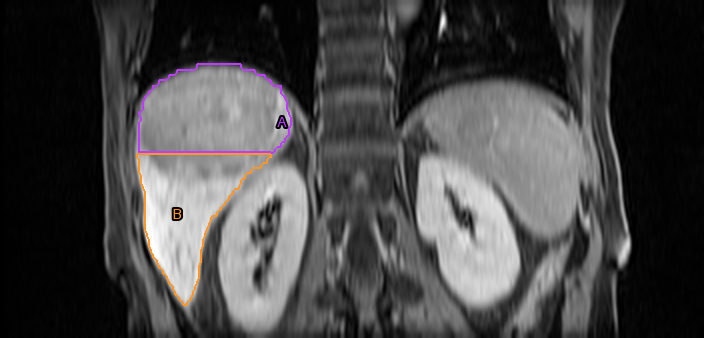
Liver MRI in the hepatobiliary phase after gadoxetic acid, coronal reformat, with lettered outlines.
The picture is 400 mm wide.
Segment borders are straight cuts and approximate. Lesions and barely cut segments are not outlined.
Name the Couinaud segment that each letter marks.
A: segment VII (right posterior section, superior)
B: segment VI (right posterior section, inferior)